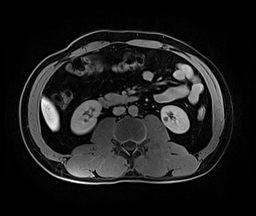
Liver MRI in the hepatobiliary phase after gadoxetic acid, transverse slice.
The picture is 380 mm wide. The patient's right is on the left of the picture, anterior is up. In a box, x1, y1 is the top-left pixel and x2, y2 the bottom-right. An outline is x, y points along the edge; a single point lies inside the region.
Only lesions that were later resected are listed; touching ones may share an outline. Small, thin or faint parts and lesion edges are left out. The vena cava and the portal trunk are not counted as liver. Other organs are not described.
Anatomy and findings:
- Liver: x1=41 y1=99 x2=58 y2=129
- Right paraspinal muscle group: x1=66 y1=150 x2=126 y2=176
- Left paraspinal muscle group: x1=135 y1=151 x2=197 y2=176
No resected lesion lies on this slice.